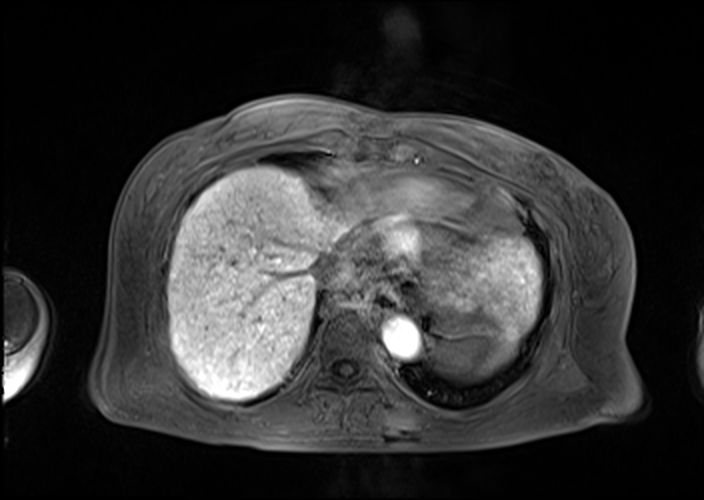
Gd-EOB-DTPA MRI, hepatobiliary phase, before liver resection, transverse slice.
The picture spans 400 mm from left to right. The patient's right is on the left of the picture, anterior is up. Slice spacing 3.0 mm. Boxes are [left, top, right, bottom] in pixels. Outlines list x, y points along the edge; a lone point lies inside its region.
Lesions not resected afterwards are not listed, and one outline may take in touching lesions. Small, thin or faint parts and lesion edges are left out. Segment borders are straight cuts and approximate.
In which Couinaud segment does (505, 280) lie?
S2.
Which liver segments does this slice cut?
S2, S4, S7 and S8.